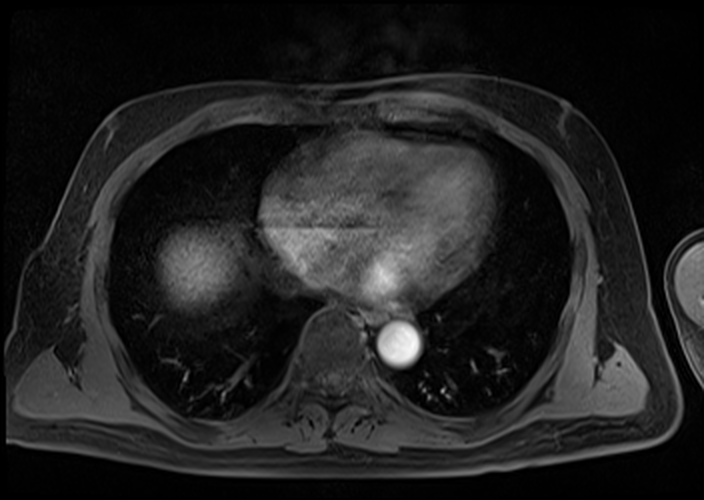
Preoperative liver MRI, hepatobiliary phase (gadoxetate), axial image.
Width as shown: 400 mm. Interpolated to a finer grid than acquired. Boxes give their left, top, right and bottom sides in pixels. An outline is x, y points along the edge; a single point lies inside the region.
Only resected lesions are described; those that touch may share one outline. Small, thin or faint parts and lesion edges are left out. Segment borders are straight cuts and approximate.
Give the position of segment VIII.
Outline (194, 238) (225, 246) (235, 258) (237, 277) (235, 285) (213, 305) (180, 313) (164, 291) (166, 282) (162, 268) (170, 248).
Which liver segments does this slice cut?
Segment VIII.
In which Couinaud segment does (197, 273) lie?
Segment VIII.